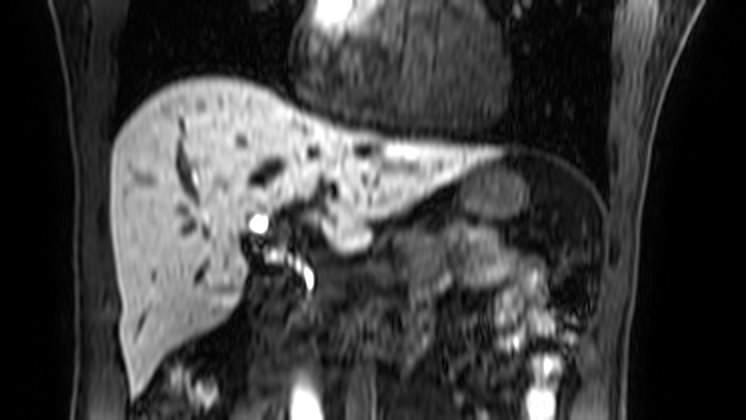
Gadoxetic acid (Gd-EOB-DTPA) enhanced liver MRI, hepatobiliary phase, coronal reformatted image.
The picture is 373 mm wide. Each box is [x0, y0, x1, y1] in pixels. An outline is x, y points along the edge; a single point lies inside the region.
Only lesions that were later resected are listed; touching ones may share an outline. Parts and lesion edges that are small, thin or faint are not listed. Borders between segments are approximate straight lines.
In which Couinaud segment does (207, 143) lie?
Segment 8.
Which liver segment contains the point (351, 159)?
Segment 2.
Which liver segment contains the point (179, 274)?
Segment 5.
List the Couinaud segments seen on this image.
Segments 1, 2, 3, 4, 5 and 8.